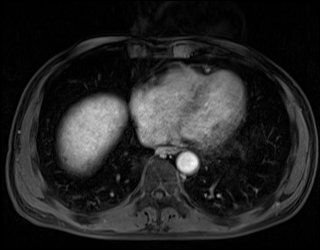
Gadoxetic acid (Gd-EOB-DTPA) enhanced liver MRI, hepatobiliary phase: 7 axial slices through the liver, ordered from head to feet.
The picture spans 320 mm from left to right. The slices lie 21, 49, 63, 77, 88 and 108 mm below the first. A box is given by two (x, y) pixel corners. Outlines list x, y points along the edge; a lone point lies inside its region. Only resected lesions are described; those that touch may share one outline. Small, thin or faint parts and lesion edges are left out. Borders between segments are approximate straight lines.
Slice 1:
Cuts segments 4, 7 and 8.
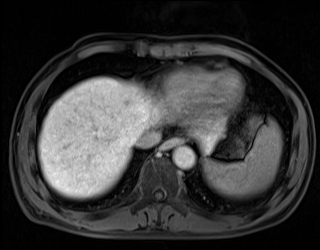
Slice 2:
Cuts segments 2, 4, 7 and 8.
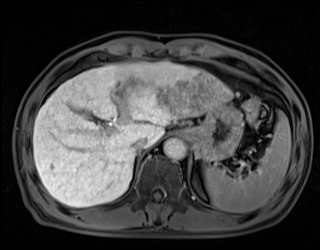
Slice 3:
Cuts segments 1, 2, 4, 7 and 8. Lesion at outline (200, 72) (220, 81) (229, 99) (199, 114) (171, 118) (157, 107) (154, 94) (134, 93) (128, 121) (118, 124) (111, 91) (119, 81) (135, 76) (146, 84) (172, 86), lying in segment 2, partly also segment 4, measuring 120 mm on this slice, hypointense to the surrounding liver.
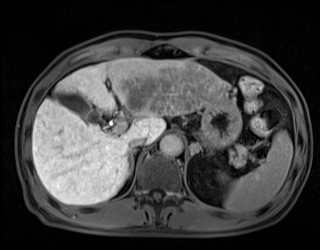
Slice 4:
Cuts segments 1, 3, 4, 5 and 6. Lesion at (117, 62)-(228, 115), located in segment 3, longest diameter 110 mm here, darker than the surrounding parenchyma.
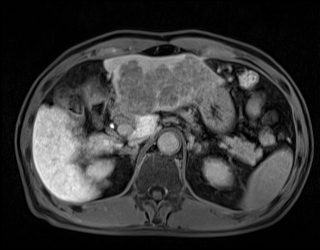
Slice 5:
Cuts segments 1, 3, 5 and 6. Lesion at (115, 54)-(218, 113), located in segment 3, longest diameter 103 mm here, darker than the surrounding parenchyma.
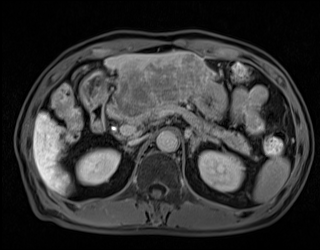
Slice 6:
Cuts segments 3, 5 and 6. Lesion at (107, 53)-(213, 121), lying in segment 3, longest diameter 112 mm here.
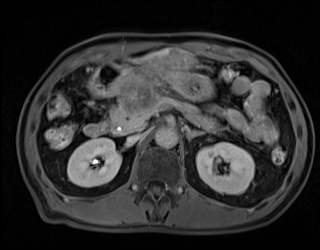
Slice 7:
Cuts segment 3. Lesion at outline (170, 47) (192, 55) (195, 59) (194, 66) (166, 80) (153, 106) (133, 113) (123, 110) (119, 99) (123, 76) (132, 69) (142, 66) (147, 57) (168, 53), located in segment 3, longest diameter 89 mm here.
Impression: lesion in segment 3 with extension into segment 2, up to 126 mm across; later resected. Pathology result on record: hepatocellular carcinoma. Non-tumoral liver on pathology: fibrosis or cirrhosis.